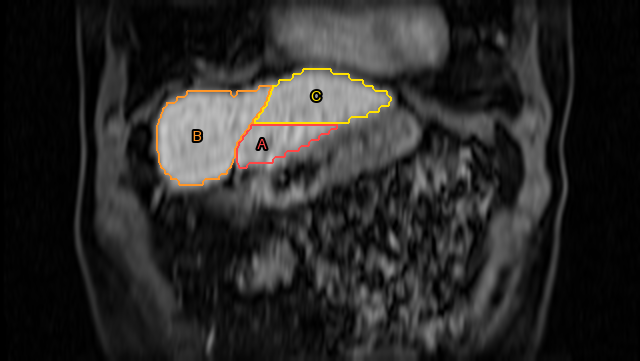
Gadoxetic acid (Gd-EOB-DTPA) enhanced liver MRI, hepatobiliary phase, coronal reformatted image, with lettered outlines.
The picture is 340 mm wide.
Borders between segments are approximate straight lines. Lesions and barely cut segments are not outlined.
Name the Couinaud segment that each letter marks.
A: Couinaud segment III
B: Couinaud segment IV
C: Couinaud segment II